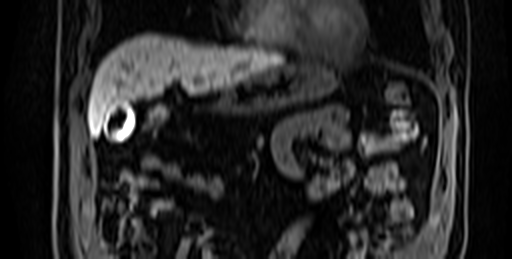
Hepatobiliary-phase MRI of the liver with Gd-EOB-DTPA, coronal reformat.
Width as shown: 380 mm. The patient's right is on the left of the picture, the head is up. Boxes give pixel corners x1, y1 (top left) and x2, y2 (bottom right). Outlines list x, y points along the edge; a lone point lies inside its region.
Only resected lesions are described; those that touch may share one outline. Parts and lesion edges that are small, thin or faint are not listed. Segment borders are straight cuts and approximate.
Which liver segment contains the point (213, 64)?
Segment II.
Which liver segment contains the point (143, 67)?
Segment IV.
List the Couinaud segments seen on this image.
Segments II, III, IV and V.